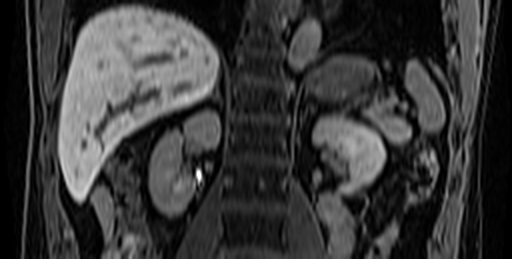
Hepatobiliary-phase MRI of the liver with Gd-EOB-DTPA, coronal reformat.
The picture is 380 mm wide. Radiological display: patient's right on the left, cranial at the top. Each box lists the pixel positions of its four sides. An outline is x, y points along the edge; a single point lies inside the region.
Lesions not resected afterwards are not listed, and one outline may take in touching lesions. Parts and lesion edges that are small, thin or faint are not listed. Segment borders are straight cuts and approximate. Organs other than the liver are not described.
Couinaud segment V: outline (68, 77) (155, 77) (153, 83) (157, 86) (145, 95) (151, 102) (149, 108) (158, 109) (159, 116) (153, 116) (119, 138) (111, 152) (105, 154) (83, 201) (76, 201) (68, 189) (58, 148). Couinaud segment VI occupies outline (156, 77) (215, 79) (209, 91) (193, 104) (173, 108) (171, 112) (160, 112) (158, 108) (150, 108) (152, 102) (148, 99) (160, 95) (158, 86) (154, 83). Couinaud segment VII: outline (158, 8) (163, 12) (170, 12) (172, 16) (180, 16) (207, 37) (219, 61) (215, 76) (148, 76) (154, 55) (152, 21) (156, 19). Couinaud segment VIII lies at outline (119, 4) (142, 4) (145, 8) (157, 8) (155, 19) (151, 21) (153, 55) (147, 76) (68, 76) (76, 41) (84, 25) (105, 8) (116, 8).
No lesion that was later resected is cut by this slice.